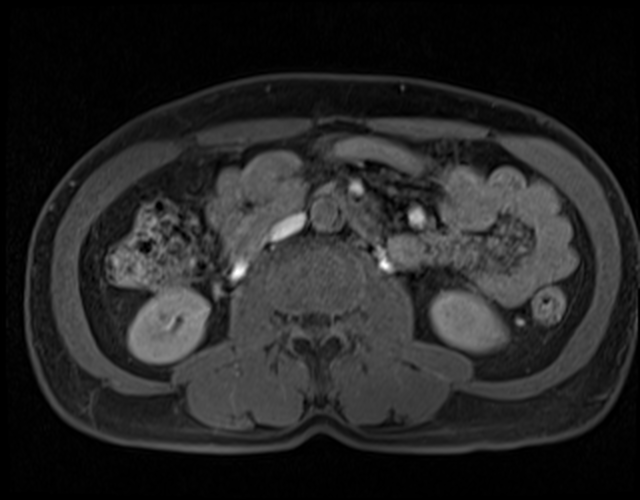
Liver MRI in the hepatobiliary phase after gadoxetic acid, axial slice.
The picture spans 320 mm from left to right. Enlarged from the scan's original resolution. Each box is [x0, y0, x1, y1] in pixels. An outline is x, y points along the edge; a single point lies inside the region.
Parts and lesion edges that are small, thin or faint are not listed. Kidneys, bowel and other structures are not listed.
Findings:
- Right paraspinal muscle group (erector spinae): outline 282,354 297,358 309,374 309,395 303,398 297,425 224,427 194,415 188,403 192,380 233,368 246,358 259,358 260,362 271,364 277,374
- Left paraspinal muscle group (erector spinae): outline 360,352 385,354 445,386 449,395 425,421 402,417 390,409 383,419 362,425 344,409 332,383 334,366